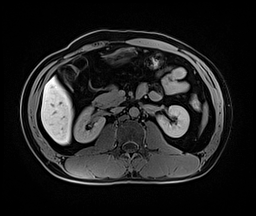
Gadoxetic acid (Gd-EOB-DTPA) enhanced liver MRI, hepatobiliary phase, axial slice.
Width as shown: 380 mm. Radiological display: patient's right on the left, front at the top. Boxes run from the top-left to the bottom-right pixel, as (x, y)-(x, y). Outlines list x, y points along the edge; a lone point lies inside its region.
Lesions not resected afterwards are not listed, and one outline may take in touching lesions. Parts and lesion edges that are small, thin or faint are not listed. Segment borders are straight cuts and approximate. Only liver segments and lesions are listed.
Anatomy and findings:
- Segment V: (54, 97)
- Segment VI: (57, 122)
No resected lesion lies on this slice.